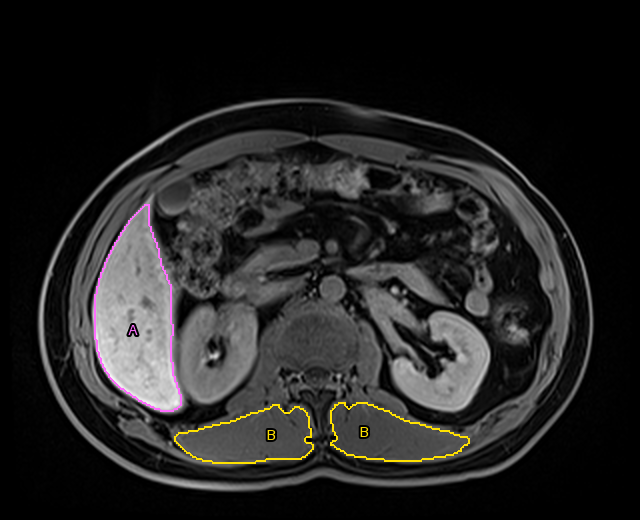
Gadoxetic acid (Gd-EOB-DTPA) enhanced liver MRI, hepatobiliary phase, transverse slice, with regions outlined and lettered.
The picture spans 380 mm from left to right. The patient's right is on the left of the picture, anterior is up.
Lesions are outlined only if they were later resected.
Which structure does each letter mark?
A: liver
B: paraspinal musculature